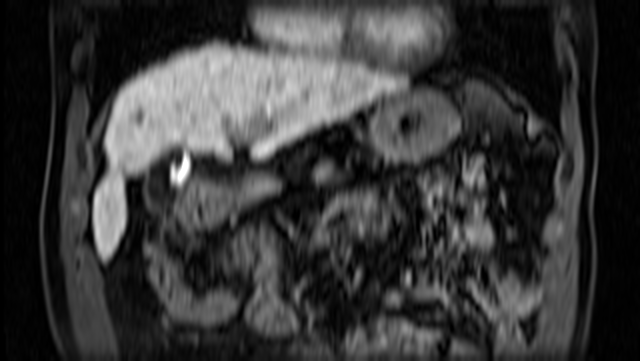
Preoperative liver MRI, hepatobiliary phase (gadoxetate), coronal reformat.
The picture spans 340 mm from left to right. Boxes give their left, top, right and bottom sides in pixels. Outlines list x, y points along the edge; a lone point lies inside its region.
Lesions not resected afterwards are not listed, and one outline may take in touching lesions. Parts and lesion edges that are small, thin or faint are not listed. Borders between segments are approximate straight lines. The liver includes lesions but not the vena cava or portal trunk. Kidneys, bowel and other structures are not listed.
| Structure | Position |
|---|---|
| liver | outline (197, 45) (238, 45) (261, 56) (330, 56) (333, 62) (400, 73) (405, 88) (283, 140) (268, 157) (255, 157) (254, 148) (270, 133) (270, 117) (253, 117) (233, 129) (230, 157) (165, 146) (144, 168) (125, 176) (125, 224) (113, 252) (102, 258) (94, 235) (94, 198) (108, 173) (106, 136) (118, 91) (137, 73) (160, 68) |
| hepatic lesion | outline (137, 107) (142, 107) (145, 114) (145, 117) (143, 117) (141, 119) (141, 122) (143, 125) (142, 129) (137, 129) (136, 125) (134, 123) (130, 122) (130, 114) (134, 113) (136, 111); lying in Couinaud segment VIII; 12 mm across on this slice; hypointense relative to the liver |